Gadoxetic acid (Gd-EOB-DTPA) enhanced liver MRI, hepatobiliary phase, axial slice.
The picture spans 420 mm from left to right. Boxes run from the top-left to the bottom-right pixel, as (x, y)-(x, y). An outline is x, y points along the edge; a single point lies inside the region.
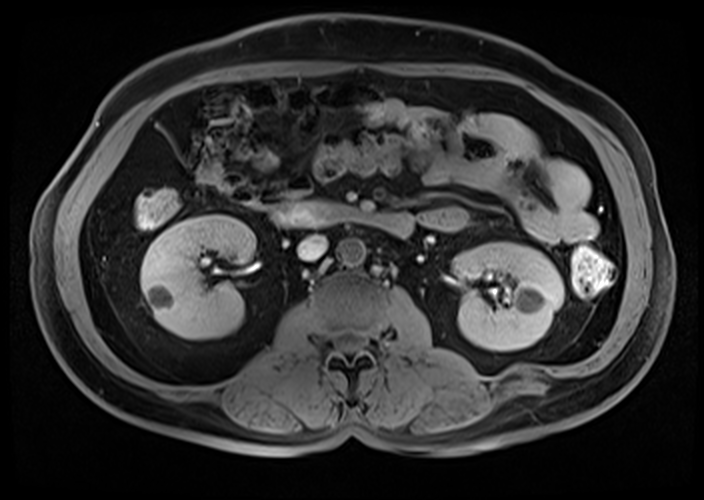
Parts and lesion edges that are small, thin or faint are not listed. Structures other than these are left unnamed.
The right paraspinal muscle group lies at (224, 366)-(345, 433). The left paraspinal muscle group lies at (360, 362)-(489, 431).